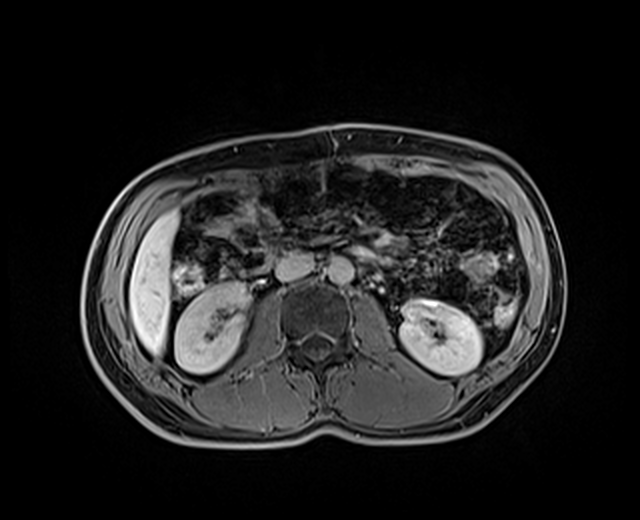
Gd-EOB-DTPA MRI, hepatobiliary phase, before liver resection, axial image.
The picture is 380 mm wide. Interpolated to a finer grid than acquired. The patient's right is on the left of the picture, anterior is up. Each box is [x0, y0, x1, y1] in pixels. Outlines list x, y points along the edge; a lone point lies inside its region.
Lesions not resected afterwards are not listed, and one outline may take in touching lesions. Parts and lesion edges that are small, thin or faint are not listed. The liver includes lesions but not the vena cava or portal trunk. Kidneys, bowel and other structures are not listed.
{"liver": "[130, 206, 179, 355]", "right paraspinal muscle group": "[194, 368, 315, 429]", "left paraspinal muscle group": "[328, 366, 453, 425]"}
This slice passes through no resected lesion.